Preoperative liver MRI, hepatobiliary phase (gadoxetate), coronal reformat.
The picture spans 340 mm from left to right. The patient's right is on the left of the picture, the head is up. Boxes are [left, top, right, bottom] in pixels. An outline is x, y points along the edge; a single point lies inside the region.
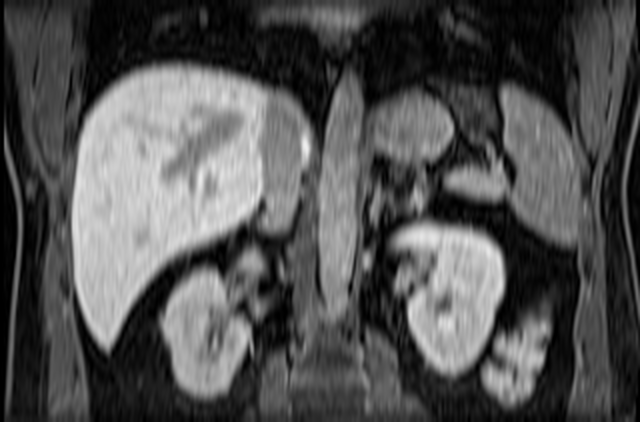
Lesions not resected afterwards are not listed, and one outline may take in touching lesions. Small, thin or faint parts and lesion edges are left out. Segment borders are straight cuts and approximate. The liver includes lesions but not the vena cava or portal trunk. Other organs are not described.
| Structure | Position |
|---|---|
| liver | outline 145,66 206,66 209,73 234,73 237,79 248,79 263,93 261,189 248,217 241,217 230,230 207,236 204,243 189,243 186,250 165,258 137,291 109,347 103,348 86,321 74,268 72,206 78,159 90,113 121,79 142,73 |
| spleen | outline 501,86 532,92 561,120 563,143 571,146 571,169 577,173 581,199 572,250 559,250 556,243 549,243 521,217 517,204 510,202 522,166 514,163 512,146 504,143 508,113 |
No resected lesion lies on this slice.